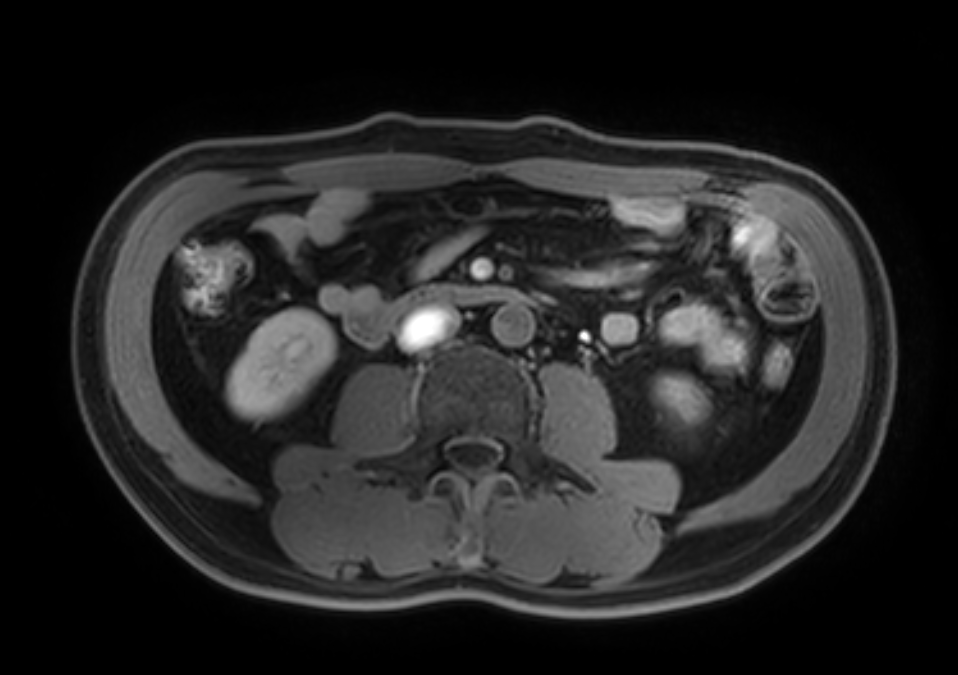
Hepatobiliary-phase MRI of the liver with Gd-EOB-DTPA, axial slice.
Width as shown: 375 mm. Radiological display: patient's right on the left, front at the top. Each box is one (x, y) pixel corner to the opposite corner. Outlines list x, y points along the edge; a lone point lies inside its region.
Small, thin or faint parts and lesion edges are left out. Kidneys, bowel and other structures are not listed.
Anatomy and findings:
- Right paraspinal musculature: (272, 467) to (463, 578)
- Left paraspinal musculature: (486, 479) to (661, 585)